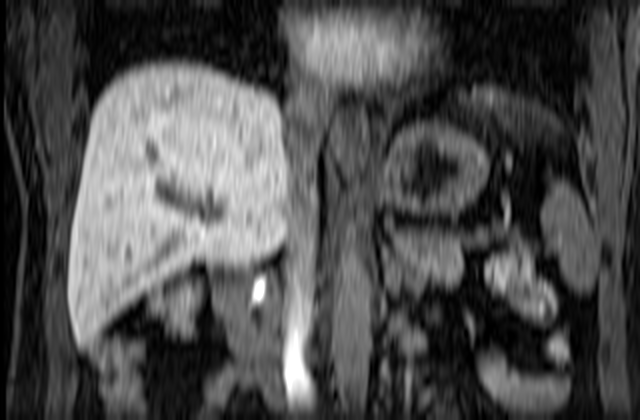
Gd-EOB-DTPA MRI, hepatobiliary phase, before liver resection, coronal reformat.
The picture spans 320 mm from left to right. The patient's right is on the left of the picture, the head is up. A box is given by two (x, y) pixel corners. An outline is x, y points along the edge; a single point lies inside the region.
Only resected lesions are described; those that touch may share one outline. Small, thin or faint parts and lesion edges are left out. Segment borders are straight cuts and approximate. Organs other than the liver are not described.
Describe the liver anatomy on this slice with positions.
Segment I: outline (283, 189) (287, 189) (287, 229) (281, 243) (277, 244) (272, 229) (272, 210) (274, 203) (280, 201). Segment IV: outline (284, 154) (287, 162) (287, 188) (283, 188) (281, 190) (281, 194) (278, 202) (273, 203) (269, 202) (268, 201) (268, 190) (272, 180) (272, 169) (274, 166) (274, 162) (282, 161) (284, 159). Segment V: outline (197, 209) (201, 217) (271, 210) (273, 250) (246, 265) (193, 258) (109, 314) (92, 342) (77, 342) (68, 306) (76, 210). Segment VIII: outline (141, 63) (202, 63) (273, 99) (283, 159) (271, 169) (272, 209) (225, 209) (222, 202) (199, 202) (196, 209) (76, 209) (96, 106) (117, 77).